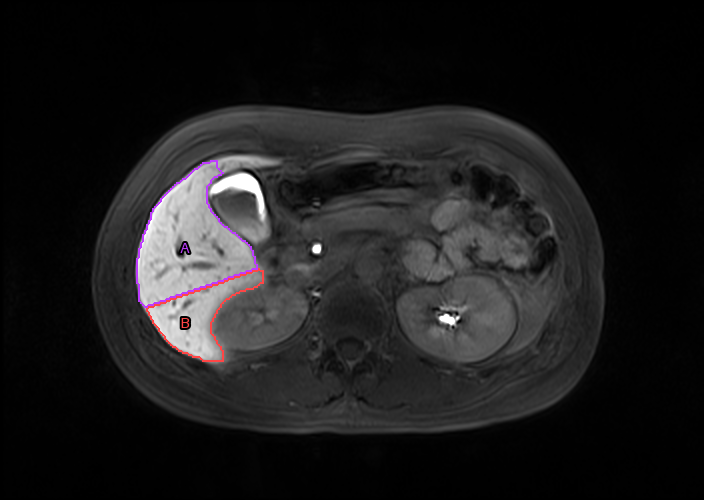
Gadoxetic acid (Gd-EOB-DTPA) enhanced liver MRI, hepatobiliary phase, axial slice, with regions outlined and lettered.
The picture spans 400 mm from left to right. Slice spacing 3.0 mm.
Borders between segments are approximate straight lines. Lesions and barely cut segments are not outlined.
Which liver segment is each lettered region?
A: segment V
B: segment VI